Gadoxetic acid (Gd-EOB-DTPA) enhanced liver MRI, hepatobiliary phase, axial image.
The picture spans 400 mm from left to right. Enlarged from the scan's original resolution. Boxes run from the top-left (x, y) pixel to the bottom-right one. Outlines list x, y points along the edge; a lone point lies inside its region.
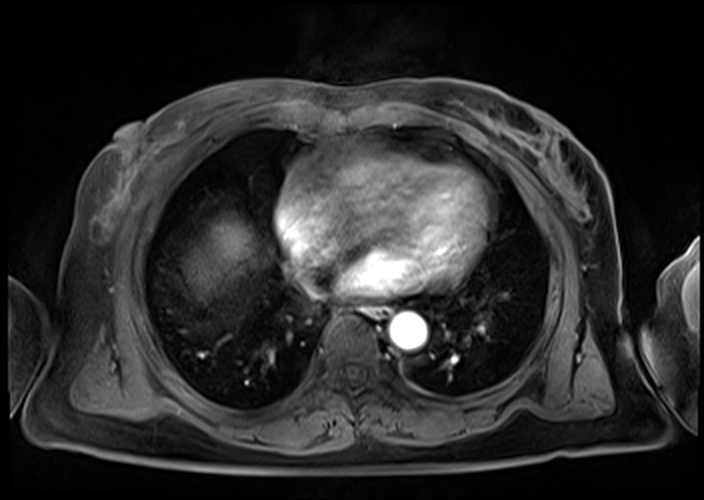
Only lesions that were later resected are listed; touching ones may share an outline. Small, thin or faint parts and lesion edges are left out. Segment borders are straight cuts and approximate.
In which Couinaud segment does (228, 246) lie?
Segment VIII.
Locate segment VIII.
Outline 224,214 241,220 251,230 255,257 227,289 211,297 202,297 194,291 188,274 202,245 204,230 212,220 223,218.
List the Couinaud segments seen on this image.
Segment VIII.